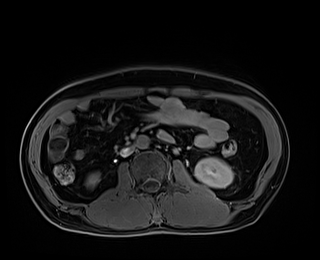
Gadoxetic acid (Gd-EOB-DTPA) enhanced liver MRI, hepatobiliary phase, axial slice.
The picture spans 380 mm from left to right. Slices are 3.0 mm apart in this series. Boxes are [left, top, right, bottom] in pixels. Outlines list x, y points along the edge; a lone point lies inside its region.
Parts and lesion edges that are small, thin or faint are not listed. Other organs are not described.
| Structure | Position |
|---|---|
| right paraspinal muscle group | [88, 198, 151, 228] |
| left paraspinal muscle group | [158, 192, 227, 225] |